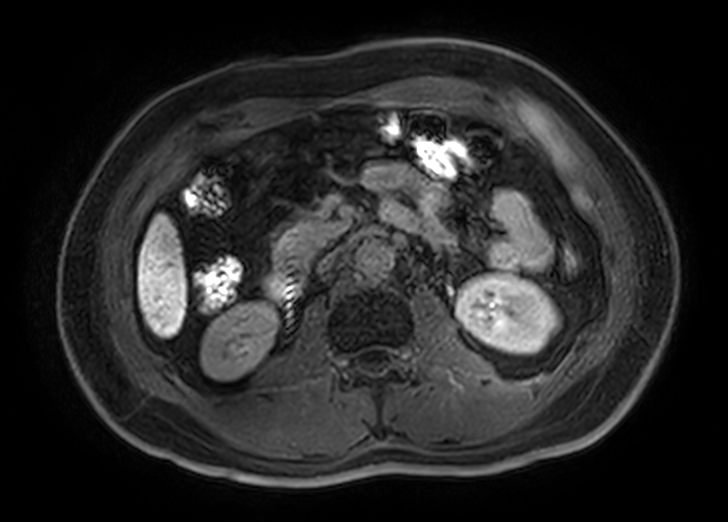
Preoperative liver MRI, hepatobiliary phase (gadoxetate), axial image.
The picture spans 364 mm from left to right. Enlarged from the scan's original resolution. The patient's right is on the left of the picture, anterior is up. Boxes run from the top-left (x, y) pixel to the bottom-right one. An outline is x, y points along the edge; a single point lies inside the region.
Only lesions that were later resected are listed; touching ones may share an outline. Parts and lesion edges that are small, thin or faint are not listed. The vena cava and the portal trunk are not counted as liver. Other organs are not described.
{"liver": "outline 160,214 175,230 185,284 183,317 171,335 160,335 152,329 138,291 140,250 152,220", "right back muscle group (paraspinal)": "outline 326,374 328,392 363,394 369,406 369,421 361,420 363,435 345,451 268,453 236,445 220,433 216,420 224,408 246,400 271,402 274,396 295,392", "left back muscle group (paraspinal)": "outline 422,382 448,386 475,384 480,388 490,382 509,382 531,390 533,401 511,429 489,439 473,443 458,443 453,437 418,441 397,427 390,429 384,417 384,404 394,390 411,390"}